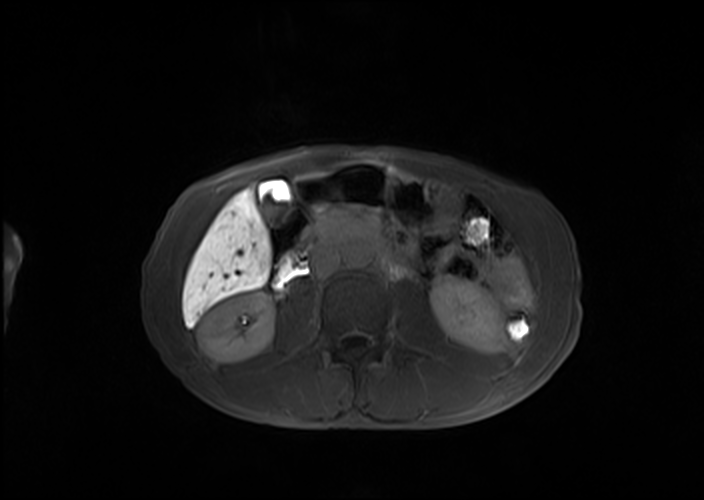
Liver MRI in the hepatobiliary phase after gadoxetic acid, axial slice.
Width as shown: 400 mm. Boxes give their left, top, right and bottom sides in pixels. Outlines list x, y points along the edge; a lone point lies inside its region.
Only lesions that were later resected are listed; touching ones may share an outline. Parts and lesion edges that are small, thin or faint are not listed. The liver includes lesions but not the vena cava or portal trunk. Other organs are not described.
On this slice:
- Liver: left=182, top=190, right=273, bottom=327
- Right back muscle group (paraspinal): left=220, top=364, right=351, bottom=419
- Left back muscle group (paraspinal): left=358, top=358, right=487, bottom=421
No resected lesion lies on this slice.